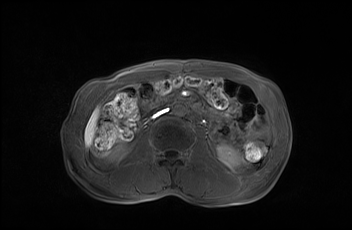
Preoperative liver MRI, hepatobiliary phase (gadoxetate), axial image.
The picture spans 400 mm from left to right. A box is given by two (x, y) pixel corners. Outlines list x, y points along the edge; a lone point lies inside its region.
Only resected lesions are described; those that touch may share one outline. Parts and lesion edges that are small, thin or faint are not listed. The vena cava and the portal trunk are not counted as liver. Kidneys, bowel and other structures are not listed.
Liver: outline (97, 108) (98, 108) (97, 109) (97, 117) (96, 118) (96, 121) (95, 122) (95, 130) (93, 132) (92, 140) (91, 141) (90, 145) (88, 147) (86, 147) (84, 145) (84, 133) (85, 132) (85, 128) (86, 127) (86, 125) (87, 124) (91, 115). Right paraspinal musculature: (147, 179). The left paraspinal musculature is seen at (176, 168)-(237, 196).
No resected lesion lies on this slice.